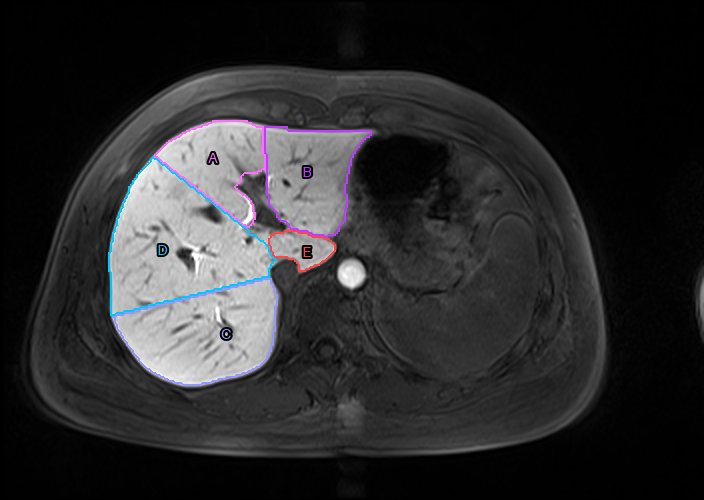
Preoperative liver MRI, hepatobiliary phase (gadoxetate), axial image, with lettered outlines.
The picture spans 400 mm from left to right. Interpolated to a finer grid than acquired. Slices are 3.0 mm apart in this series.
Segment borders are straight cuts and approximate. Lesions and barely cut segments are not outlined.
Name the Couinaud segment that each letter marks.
A: segment IV
B: segment III
C: segment VII
D: segment VIII
E: segment I